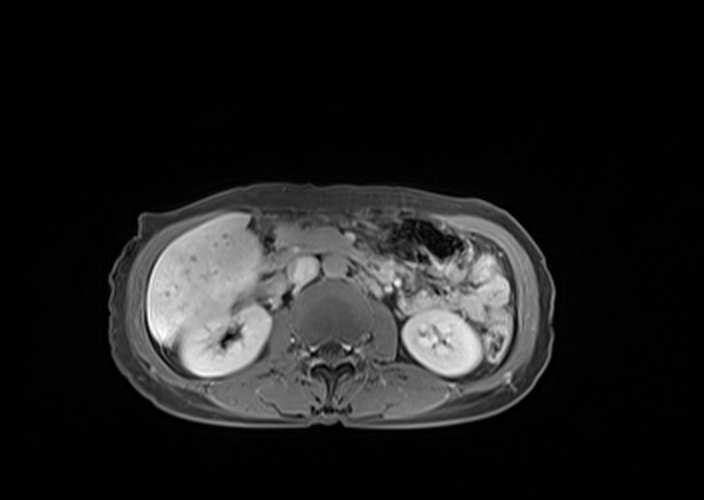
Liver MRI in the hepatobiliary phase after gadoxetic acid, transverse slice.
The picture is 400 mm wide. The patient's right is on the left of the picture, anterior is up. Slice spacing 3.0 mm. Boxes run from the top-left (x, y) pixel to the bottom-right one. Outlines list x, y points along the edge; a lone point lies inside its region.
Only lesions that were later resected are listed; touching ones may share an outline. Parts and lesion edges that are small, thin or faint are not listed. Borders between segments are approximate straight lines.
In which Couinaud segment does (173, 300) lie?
Segment VI.
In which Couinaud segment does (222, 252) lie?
Segment V.
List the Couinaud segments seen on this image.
Segments V and VI.